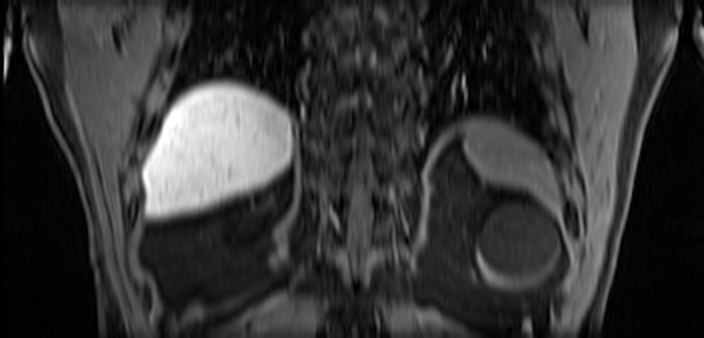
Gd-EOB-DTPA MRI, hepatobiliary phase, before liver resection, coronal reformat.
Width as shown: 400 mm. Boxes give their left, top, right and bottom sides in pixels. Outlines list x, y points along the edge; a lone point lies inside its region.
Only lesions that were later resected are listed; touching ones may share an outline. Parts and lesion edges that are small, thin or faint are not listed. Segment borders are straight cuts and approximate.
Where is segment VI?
left=142, top=132, right=293, bottom=221.
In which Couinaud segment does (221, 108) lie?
Segment VII.
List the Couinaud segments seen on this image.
Segments VI and VII.
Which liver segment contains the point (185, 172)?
Segment VI.
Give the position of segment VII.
left=162, top=85, right=289, bottom=131.